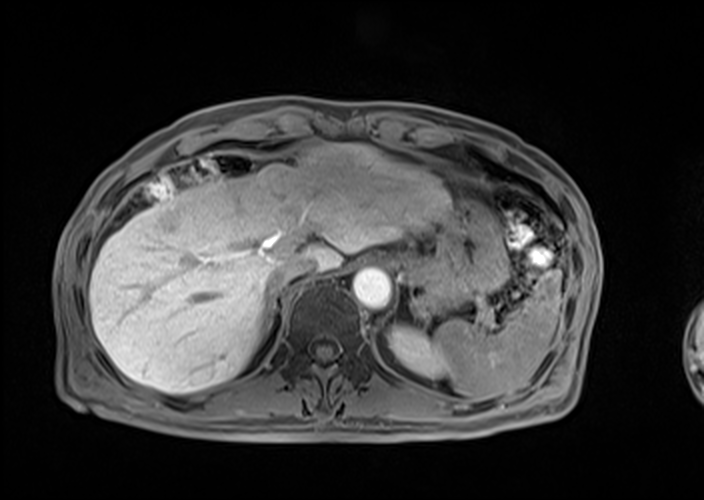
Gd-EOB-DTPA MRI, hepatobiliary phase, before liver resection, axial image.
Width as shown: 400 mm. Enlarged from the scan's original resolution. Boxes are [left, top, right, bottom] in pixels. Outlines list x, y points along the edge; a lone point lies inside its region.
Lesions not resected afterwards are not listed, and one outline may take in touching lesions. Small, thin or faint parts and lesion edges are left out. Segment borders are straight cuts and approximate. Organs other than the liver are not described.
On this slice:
- Segment I: outline 314,244 325,244 332,250 339,252 343,256 343,263 327,271 318,271 316,258 306,251
- Segment II: outline 332,144 371,146 390,162 435,174 445,193 451,196 453,209 441,221 408,231 393,241 370,243 355,253 340,251 335,243 328,243 323,235 316,233 302,167
- Segment IV: outline 270,164 303,168 315,229 288,227 287,231 278,231 254,243 146,213 180,194 220,180 251,176
- Segment VII: outline 264,280 271,281 265,290 263,329 253,355 239,371 195,391 162,393 132,379 114,363 94,331 96,322 105,322 109,326 112,320 132,314 145,314 184,300
- Segment VIII: outline 138,212 253,242 255,255 273,268 273,275 271,279 112,319 109,325 105,321 94,323 90,305 92,270 104,242
No lesion that was later resected is cut by this slice.